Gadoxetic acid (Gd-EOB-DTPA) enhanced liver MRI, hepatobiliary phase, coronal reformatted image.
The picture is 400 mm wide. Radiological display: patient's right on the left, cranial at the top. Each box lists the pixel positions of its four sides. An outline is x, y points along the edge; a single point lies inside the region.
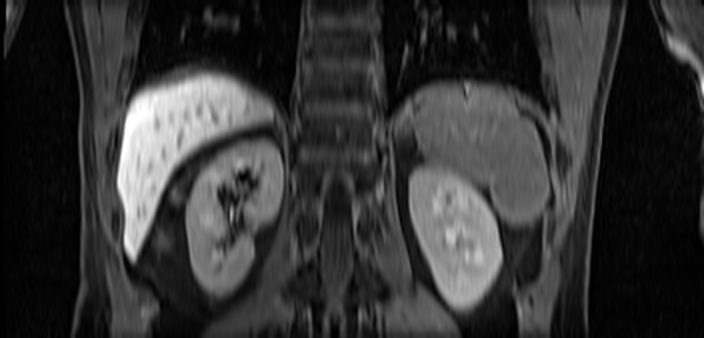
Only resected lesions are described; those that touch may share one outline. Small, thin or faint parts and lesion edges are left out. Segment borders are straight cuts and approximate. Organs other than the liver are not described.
Couinaud segment VI: outline (123, 137) (217, 138) (216, 142) (202, 142) (191, 157) (183, 157) (179, 167) (173, 170) (163, 186) (134, 263) (130, 262) (124, 246) (124, 207) (116, 188). Couinaud segment VII: outline (189, 74) (224, 74) (227, 79) (236, 79) (239, 85) (245, 85) (255, 95) (264, 95) (271, 107) (269, 125) (239, 131) (236, 136) (124, 136) (128, 107) (135, 95) (148, 90) (150, 85) (158, 85) (161, 79) (186, 79).
No lesion that was later resected is cut by this slice.